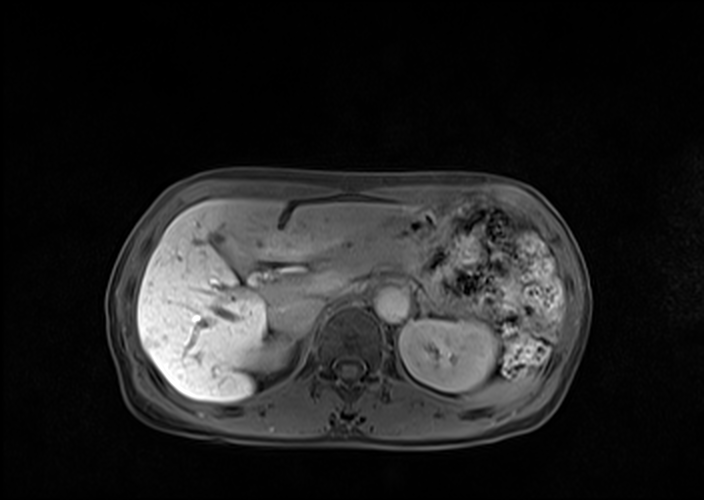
Preoperative liver MRI, hepatobiliary phase (gadoxetate), axial image.
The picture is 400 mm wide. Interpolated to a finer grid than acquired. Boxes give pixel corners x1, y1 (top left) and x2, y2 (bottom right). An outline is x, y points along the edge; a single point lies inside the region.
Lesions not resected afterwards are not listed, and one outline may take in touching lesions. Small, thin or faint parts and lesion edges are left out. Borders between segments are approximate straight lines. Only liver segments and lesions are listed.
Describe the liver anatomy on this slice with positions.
Segment III is seen at outline 304,204 409,204 411,207 363,237 313,257 292,261 292,242 282,230 288,225 292,212. Segment IV: outline 204,200 285,202 277,218 277,227 291,242 291,261 262,261 244,253 225,237 216,239 194,211. Segment V is seen at outline 186,208 193,208 211,232 209,241 229,264 245,291 263,298 265,329 160,369 140,337 138,294 150,256 160,245 170,224. Segment VI occupies outline 262,332 261,339 247,352 241,366 241,373 253,380 253,393 245,399 235,403 194,401 162,375 166,368.
No lesion that was later resected is cut by this slice.